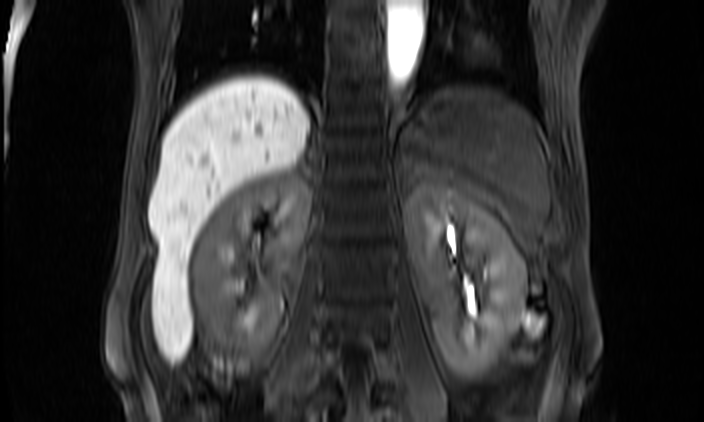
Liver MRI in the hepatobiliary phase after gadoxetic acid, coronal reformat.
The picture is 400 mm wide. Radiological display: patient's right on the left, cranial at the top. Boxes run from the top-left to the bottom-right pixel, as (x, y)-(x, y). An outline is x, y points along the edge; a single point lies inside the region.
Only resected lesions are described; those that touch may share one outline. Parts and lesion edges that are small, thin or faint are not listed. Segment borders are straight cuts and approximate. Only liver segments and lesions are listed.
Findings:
- Segment VI: outline (155, 184) (239, 185) (215, 207) (191, 244) (189, 299) (195, 317) (195, 336) (187, 349) (187, 357) (180, 363) (169, 363) (154, 341) (152, 286) (158, 249) (148, 220) (148, 207)
- Segment VII: outline (235, 74) (272, 74) (282, 84) (290, 84) (299, 96) (309, 130) (293, 172) (265, 173) (262, 178) (249, 178) (246, 184) (157, 184) (162, 138) (180, 106) (215, 79) (232, 79)
This slice passes through no resected lesion.